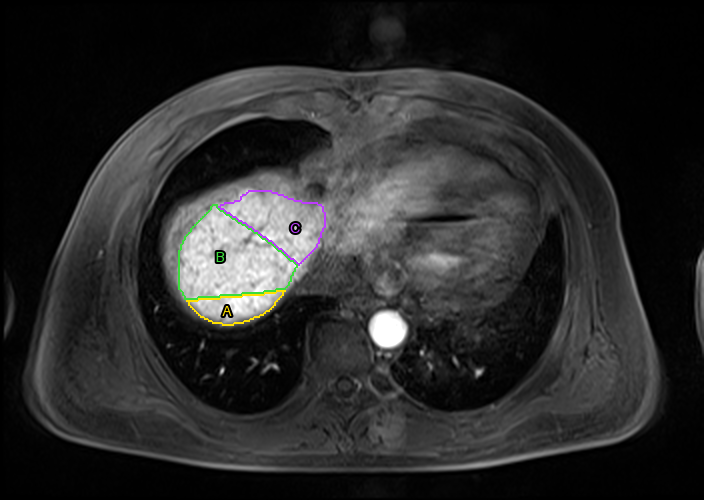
Gd-EOB-DTPA MRI, hepatobiliary phase, before liver resection, axial slice, with lettered outlines.
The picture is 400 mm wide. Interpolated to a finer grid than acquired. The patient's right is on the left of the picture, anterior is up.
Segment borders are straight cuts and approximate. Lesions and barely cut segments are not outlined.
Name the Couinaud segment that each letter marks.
A: S7
B: S8
C: S4